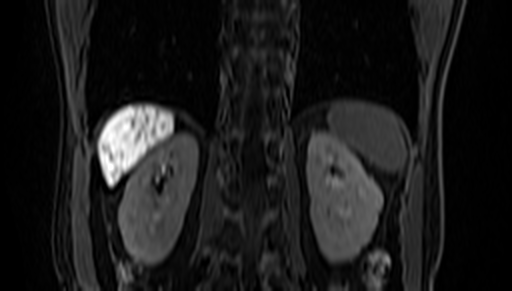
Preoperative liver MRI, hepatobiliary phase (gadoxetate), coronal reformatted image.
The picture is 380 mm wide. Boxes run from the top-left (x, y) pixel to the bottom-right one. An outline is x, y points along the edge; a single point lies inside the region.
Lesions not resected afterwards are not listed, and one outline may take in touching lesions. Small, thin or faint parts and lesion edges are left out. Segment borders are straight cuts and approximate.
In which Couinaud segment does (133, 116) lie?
Segment VII.
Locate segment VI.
Outline 105,129 170,129 171,132 163,140 151,144 137,158 134,165 130,165 110,184 106,180 98,152 100,138.
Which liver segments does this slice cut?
Segments VI and VII.
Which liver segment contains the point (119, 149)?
Segment VI.